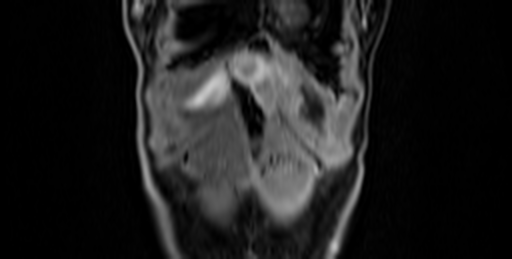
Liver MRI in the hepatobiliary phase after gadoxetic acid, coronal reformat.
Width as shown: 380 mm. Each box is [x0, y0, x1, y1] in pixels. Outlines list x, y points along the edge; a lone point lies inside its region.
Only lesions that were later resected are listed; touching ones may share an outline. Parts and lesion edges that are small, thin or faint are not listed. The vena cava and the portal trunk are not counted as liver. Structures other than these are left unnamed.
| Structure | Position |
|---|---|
| liver | outline 220,69 225,74 227,82 225,95 220,100 207,100 205,104 190,104 192,98 and point (268, 78) |